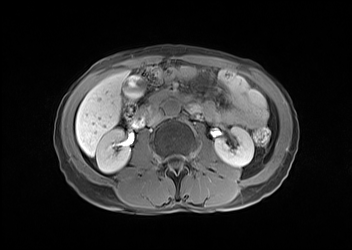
Gd-EOB-DTPA MRI, hepatobiliary phase, before liver resection, axial slice.
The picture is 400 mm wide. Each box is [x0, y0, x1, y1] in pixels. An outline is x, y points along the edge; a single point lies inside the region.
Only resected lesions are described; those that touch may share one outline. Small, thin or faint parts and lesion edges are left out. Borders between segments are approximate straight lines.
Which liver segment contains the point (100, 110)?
S5.
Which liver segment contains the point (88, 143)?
S6.
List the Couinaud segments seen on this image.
S5 and S6.